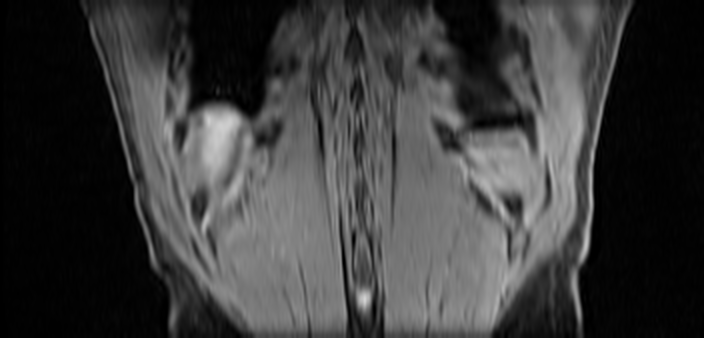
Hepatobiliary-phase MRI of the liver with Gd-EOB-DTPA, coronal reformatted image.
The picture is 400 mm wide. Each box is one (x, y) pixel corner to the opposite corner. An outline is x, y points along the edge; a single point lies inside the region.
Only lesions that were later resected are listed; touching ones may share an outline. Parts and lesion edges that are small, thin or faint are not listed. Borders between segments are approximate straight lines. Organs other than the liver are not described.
S6 lies at (211, 161).
No lesion that was later resected is cut by this slice.